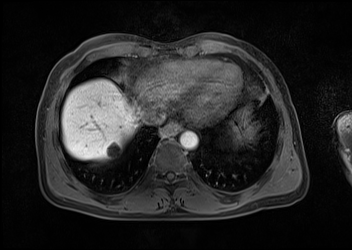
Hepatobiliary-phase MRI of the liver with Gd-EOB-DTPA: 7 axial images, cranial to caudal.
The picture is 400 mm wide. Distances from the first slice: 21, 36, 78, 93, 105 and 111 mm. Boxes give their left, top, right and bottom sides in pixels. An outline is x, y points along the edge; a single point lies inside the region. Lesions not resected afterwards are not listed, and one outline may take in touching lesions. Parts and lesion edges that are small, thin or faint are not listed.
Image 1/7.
Shows the liver.
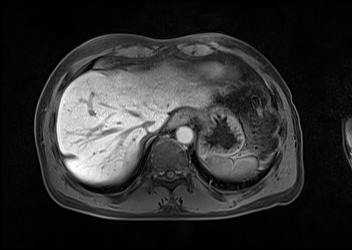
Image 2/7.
Shows the liver.
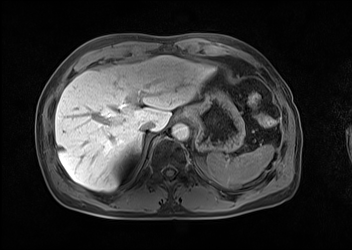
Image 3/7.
Shows the liver.
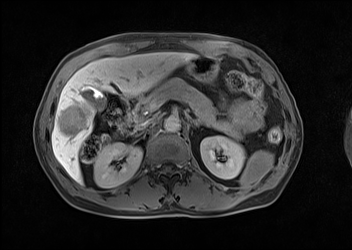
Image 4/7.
Shows the liver. Lesion at left=58, top=105, right=87, bottom=137, longest diameter 40 mm here, hypointense to the surrounding liver.
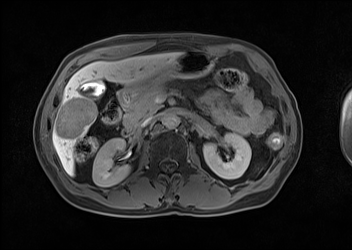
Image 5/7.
Shows the liver. Lesion at left=55, top=97, right=97, bottom=138, longest diameter 56 mm here, hypointense to the surrounding liver.
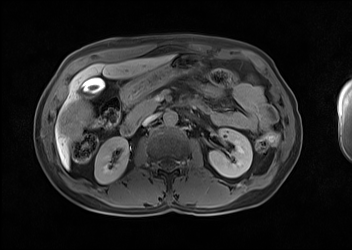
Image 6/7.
Shows the liver. Lesion at left=58, top=99, right=93, bottom=138, measuring 50 mm on this slice, hypointense to the surrounding liver.
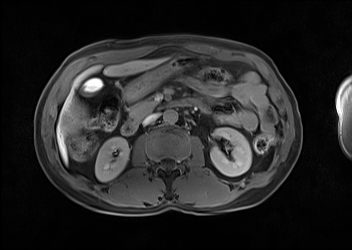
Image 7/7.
Shows the liver. Lesion at left=62, top=101, right=83, bottom=132, longest diameter 37 mm here, hypointense relative to the liver.
Impression: lesion, up to 56 mm across; later resected. Pathology result on record: hepatocellular carcinoma.